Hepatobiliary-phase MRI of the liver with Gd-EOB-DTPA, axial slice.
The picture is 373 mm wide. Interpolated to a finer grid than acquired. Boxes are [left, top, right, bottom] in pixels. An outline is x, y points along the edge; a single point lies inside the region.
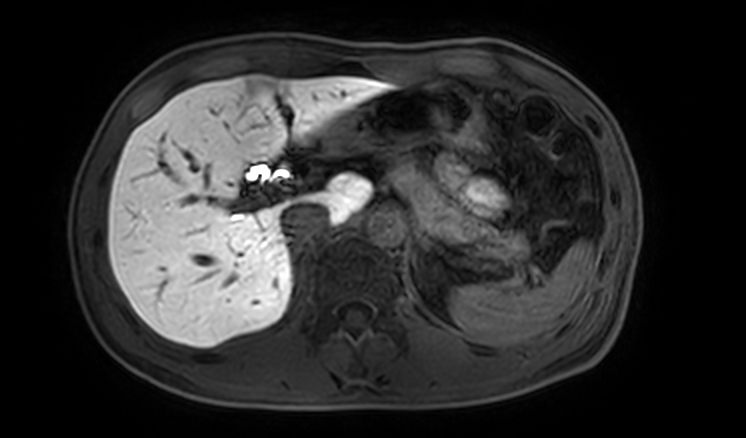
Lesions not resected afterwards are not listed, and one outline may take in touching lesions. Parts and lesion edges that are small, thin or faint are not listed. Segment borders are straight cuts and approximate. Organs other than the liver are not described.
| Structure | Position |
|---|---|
| segment 1 | outline 340,174 359,176 371,184 373,191 361,209 352,211 341,223 328,223 330,212 323,205 313,201 300,201 298,198 316,192 325,192 328,182 |
| segment 3 | outline 290,76 369,76 391,82 399,91 382,91 373,99 326,119 315,131 310,131 294,143 290,135 294,110 278,95 282,91 278,84 |
| segment 4 | outline 236,74 267,76 281,90 277,101 285,126 281,151 269,159 252,159 243,171 199,137 158,113 160,106 182,92 |
| segment 5 | outline 152,112 193,134 243,172 237,180 241,195 227,206 232,220 243,220 256,210 280,202 287,204 281,208 285,251 116,277 110,249 112,178 134,128 |
| segment 6 | outline 274,252 285,252 289,260 289,295 279,319 269,329 219,345 192,345 156,333 138,317 118,281 124,276 |
No lesion that was later resected is cut by this slice.